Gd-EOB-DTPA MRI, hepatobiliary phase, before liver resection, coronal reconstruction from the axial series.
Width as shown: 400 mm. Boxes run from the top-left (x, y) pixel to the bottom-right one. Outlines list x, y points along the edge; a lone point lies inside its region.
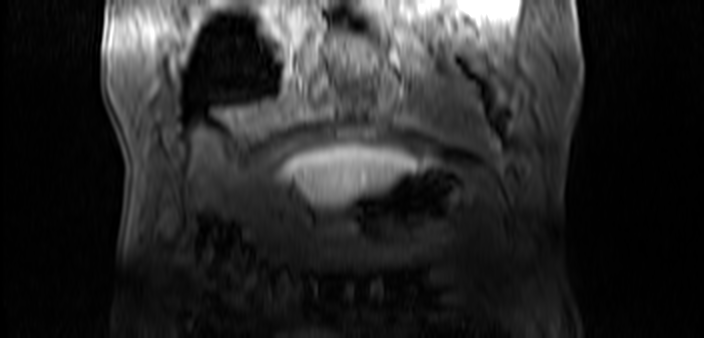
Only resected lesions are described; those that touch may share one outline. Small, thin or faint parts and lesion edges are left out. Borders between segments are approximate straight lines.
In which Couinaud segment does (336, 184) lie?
S3.
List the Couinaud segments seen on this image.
S3 and S4.
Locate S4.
Outline 325,148 363,148 363,151 353,152 351,157 341,157 338,163 325,163 322,168 309,168 306,173 284,172 290,159 297,158 299,153 322,153.